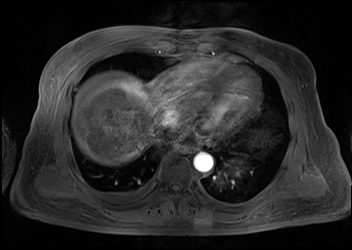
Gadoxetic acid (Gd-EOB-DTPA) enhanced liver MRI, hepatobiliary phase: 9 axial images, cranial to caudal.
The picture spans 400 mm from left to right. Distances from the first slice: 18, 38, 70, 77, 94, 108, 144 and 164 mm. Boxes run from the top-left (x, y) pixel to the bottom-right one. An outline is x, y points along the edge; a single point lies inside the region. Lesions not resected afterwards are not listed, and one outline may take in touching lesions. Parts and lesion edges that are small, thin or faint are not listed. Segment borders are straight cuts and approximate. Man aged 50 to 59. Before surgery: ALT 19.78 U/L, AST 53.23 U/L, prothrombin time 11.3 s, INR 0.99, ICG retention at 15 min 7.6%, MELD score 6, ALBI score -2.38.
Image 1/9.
Shows segment VII. Hepatic lesion at (74, 86) to (149, 160), lying in segment VII, 87 mm across on this slice.
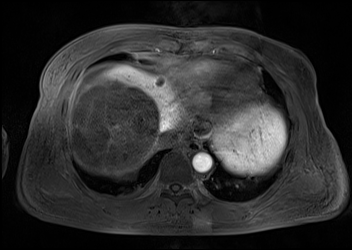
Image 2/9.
Shows the liver. Hepatic lesion at (71, 78) to (160, 173), measuring 114 mm on this slice, hypointense relative to the liver.
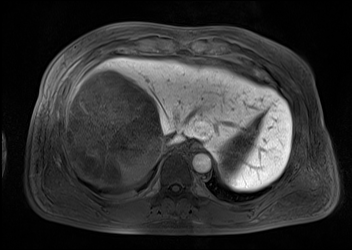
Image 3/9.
Shows the liver. Hepatic lesion at (65, 69) to (163, 189), longest diameter 138 mm here, hypointense to the surrounding liver.
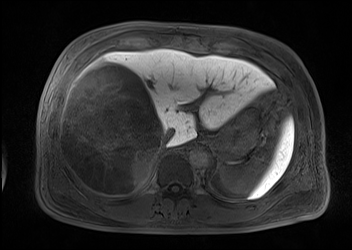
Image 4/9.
Shows the liver. Hepatic lesion at (60, 62) to (164, 197), longest diameter 155 mm here, hypointense relative to the liver.
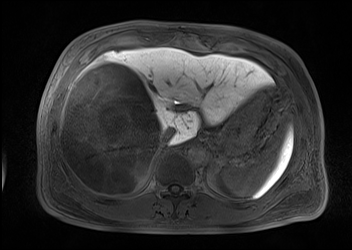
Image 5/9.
Shows the liver. Hepatic lesion at (59, 62) to (163, 197), measuring 156 mm on this slice, hypointense to the surrounding liver.
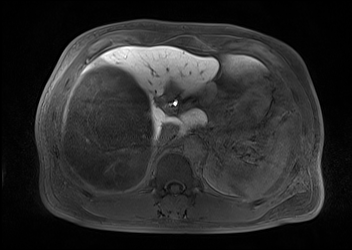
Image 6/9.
Shows the liver. Hepatic lesion at (60, 64) to (156, 193), 149 mm across on this slice, hypointense relative to the liver.
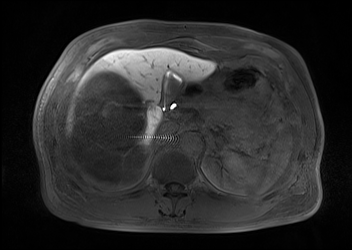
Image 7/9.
Shows the liver. Hepatic lesion at (65, 68) to (149, 189), 141 mm across on this slice, darker than the surrounding parenchyma.
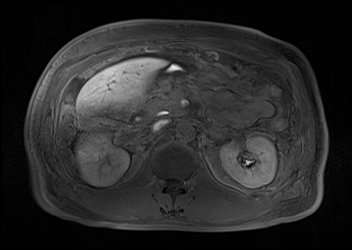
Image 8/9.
Shows segments V and VI.
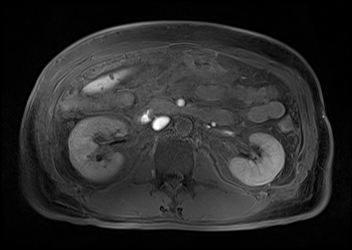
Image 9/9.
Shows segment VI.
Overall: hepatic lesion, up to 156 mm across; later resected. Pathology after resection: hepatocellular carcinoma.
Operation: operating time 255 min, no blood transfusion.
No post-hepatectomy liver failure of grade B or C was recorded.